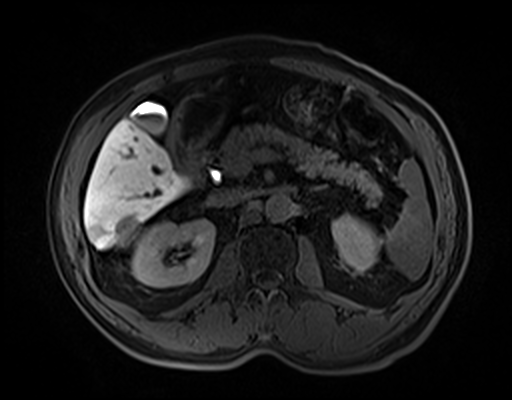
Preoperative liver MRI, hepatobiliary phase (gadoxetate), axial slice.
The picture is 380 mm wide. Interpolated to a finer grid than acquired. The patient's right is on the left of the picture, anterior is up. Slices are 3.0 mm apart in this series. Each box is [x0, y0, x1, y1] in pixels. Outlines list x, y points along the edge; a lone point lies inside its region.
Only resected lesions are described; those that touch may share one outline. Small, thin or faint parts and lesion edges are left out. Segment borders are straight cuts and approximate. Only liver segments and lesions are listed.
Segment V: outline 122,120 145,132 167,154 171,169 185,180 185,187 181,191 166,189 147,193 86,195 98,154 108,134. Segment VI: outline 166,190 175,190 179,193 146,217 137,237 125,247 112,245 107,249 98,249 88,237 84,223 86,196 147,194. The liver lesion is seen at outline 126,216 135,216 141,224 141,231 127,245 120,245 114,239 114,226 118,220, in segment VI, measuring 24 mm on this slice, hypointense to the surrounding liver.